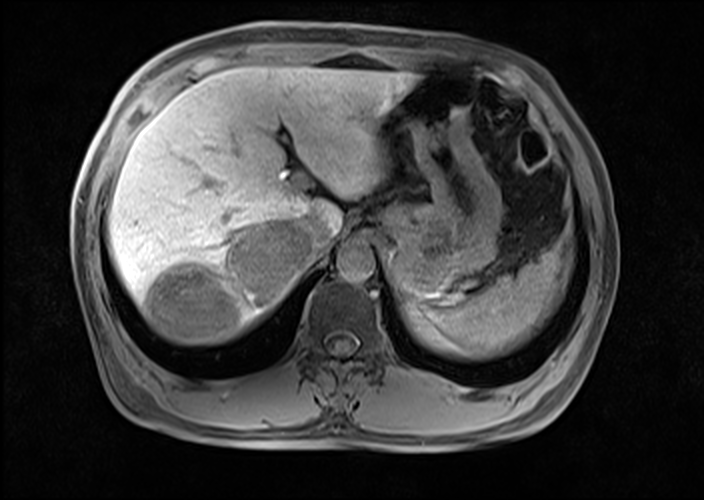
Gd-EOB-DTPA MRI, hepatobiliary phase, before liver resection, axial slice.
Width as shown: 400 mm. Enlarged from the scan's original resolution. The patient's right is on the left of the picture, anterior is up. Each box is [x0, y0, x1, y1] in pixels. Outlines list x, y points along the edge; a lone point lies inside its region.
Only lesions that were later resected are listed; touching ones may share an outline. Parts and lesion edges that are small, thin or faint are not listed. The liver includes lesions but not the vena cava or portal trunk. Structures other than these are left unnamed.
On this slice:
- Liver: [110, 66, 423, 345]
- Spleen: outline 546,254 553,254 555,263 543,311 503,345 493,349 464,345 428,319 432,310 459,308 461,312 480,292 517,280 522,270 535,268
- Hepatic lesion: [142, 222, 313, 345]; 105 mm across on this slice; hypointense relative to the liver